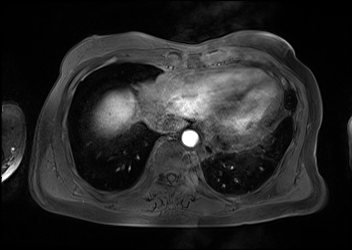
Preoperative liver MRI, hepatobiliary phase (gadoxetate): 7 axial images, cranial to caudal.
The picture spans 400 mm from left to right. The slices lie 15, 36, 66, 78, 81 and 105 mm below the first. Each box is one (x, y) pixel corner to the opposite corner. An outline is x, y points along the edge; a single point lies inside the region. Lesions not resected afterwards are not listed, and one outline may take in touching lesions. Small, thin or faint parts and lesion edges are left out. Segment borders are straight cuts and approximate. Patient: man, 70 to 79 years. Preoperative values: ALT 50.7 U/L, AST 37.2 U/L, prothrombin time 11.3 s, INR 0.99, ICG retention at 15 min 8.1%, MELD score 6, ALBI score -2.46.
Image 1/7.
Shows S8.
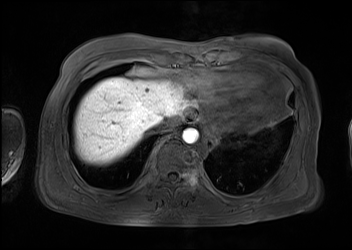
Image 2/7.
Shows S2, S4, S7 and S8.
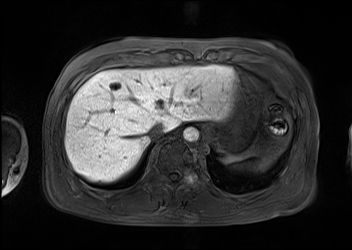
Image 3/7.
Shows S1, S2, S4, S7 and S8.
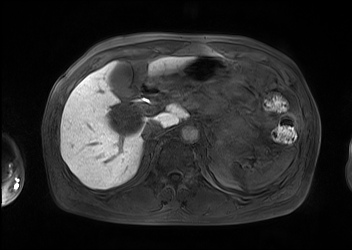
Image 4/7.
Shows S1, S3, S4, S5 and S6. Liver lesion at (108, 105) to (143, 134), located in S5, longest diameter 42 mm here, hypointense relative to the liver.
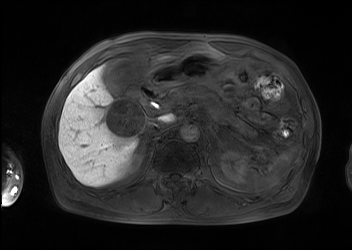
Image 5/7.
Shows S1, S5 and S6. Liver lesion at (106, 100) to (144, 137), located in S5, measuring 46 mm on this slice, darker than the surrounding parenchyma.
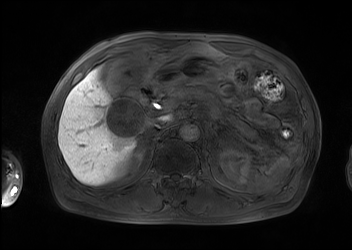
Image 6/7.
Shows S5 and S6. Liver lesion at (106, 100) to (143, 137), in S5, 46 mm across on this slice, darker than the surrounding parenchyma.
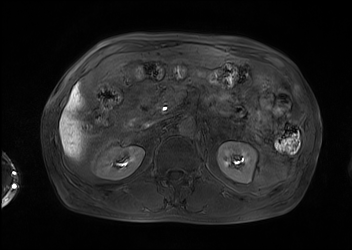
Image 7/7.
Shows the liver.
Impression: liver lesion in S5, up to 46 mm across; later resected. Pathology after resection: hepatocellular carcinoma.
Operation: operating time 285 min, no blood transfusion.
Outcome: no grade B/C post-hepatectomy liver failure.